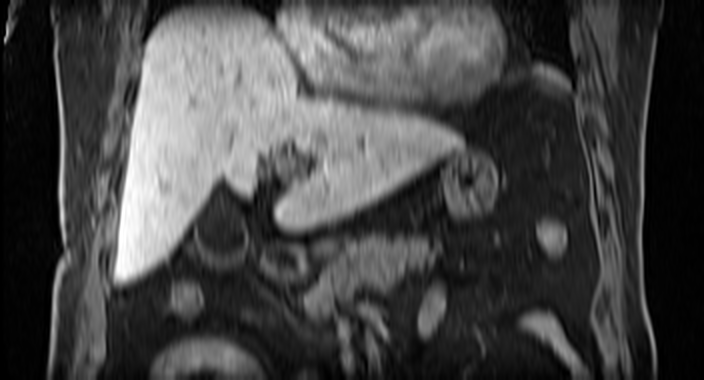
Hepatobiliary-phase MRI of the liver with Gd-EOB-DTPA, coronal reconstruction from the axial series.
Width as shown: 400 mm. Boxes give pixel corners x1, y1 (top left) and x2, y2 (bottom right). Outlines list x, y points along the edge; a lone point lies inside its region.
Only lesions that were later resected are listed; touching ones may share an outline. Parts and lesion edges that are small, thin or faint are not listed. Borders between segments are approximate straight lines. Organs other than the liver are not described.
Segment 2 lies at x1=294 y1=105 x2=463 y2=189. Segment 3 lies at x1=272 y1=190 x2=393 y2=231. Segment 4 is seen at outline 256,16 297,75 297,98 317,101 295,106 311,112 307,141 317,146 303,157 258,163 257,188 243,200 216,172 226,167 224,149 203,142 200,133 205,121 256,104. Segment 5 occupies x1=112 y1=185 x2=211 y2=289. Segment 8 lies at outline 188,0 231,0 243,11 253,11 255,104 236,105 234,115 203,122 201,141 217,143 223,149 225,167 215,170 219,178 212,184 124,184 146,43 162,17 170,16.
No lesion that was later resected is cut by this slice.